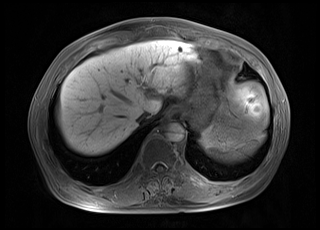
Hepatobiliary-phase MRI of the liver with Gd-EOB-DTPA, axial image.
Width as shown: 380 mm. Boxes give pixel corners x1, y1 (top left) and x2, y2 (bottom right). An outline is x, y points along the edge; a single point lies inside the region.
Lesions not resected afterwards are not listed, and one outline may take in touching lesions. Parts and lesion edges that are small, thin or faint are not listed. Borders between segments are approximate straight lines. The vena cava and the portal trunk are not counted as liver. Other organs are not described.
The liver is seen at x1=59 y1=40 x2=202 y2=154. The spleen occupies outline 252,140 259,141 260,144 253,153 242,159 223,162 213,158 206,152 206,150 210,148 216,148 221,152 232,152.